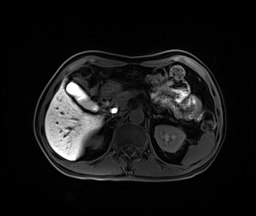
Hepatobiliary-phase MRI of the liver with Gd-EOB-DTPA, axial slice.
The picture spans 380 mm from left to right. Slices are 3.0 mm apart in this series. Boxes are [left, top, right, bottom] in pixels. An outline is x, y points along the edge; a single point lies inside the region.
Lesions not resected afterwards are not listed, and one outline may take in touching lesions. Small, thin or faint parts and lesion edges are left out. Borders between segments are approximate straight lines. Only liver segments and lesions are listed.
Anatomy and findings:
- S5: outline 61,85 62,85 65,93 70,98 72,102 74,103 83,113 96,116 100,120 45,123 45,118 50,103
- S6: [45, 121, 100, 159]